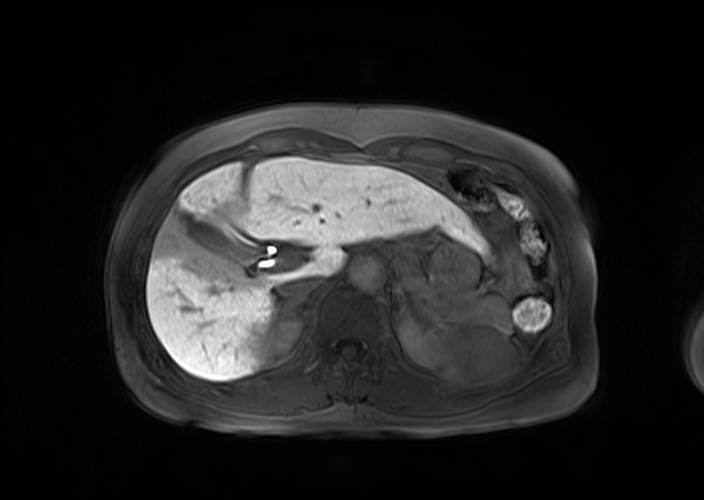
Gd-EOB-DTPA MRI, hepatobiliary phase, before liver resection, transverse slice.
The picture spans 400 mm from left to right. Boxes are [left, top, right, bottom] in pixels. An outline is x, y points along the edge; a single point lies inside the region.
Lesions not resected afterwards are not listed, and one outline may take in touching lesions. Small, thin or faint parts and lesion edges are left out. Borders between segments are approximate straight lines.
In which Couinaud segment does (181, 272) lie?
S5.
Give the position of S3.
[240, 158, 487, 255].
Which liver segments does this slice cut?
S1, S3, S4, S5 and S6.